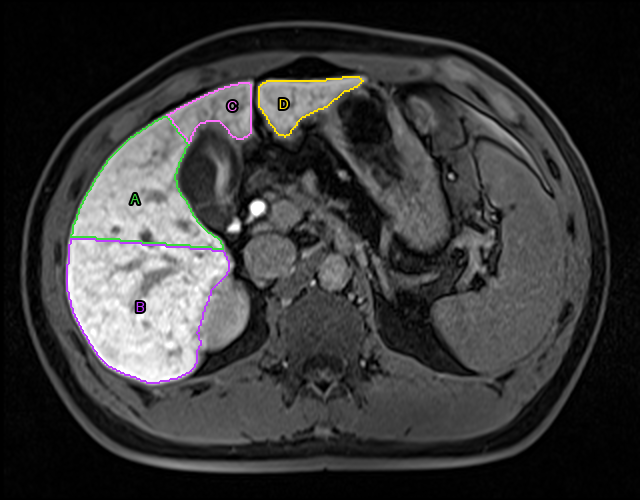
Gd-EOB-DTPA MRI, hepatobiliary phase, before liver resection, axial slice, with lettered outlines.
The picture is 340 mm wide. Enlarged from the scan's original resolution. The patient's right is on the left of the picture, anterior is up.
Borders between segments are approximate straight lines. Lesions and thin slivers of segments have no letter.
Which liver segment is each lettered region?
A: segment 5
B: segment 6
C: segment 4
D: segment 3